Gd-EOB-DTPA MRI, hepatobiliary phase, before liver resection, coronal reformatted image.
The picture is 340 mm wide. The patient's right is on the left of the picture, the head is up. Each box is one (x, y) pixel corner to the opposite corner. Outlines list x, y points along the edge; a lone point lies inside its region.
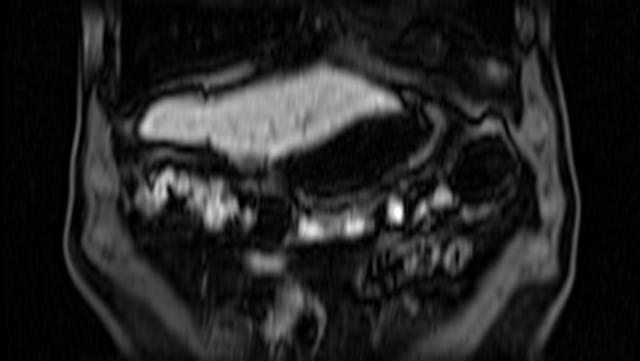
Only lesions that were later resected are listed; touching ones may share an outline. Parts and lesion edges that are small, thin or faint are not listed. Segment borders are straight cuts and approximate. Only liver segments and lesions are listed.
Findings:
- Segment II (left lateral section, superior): (319, 103)
- Segment III (left lateral section, inferior): (261, 152)
- Segment IV (left medial section): (191, 120)
No resected lesion lies on this slice.